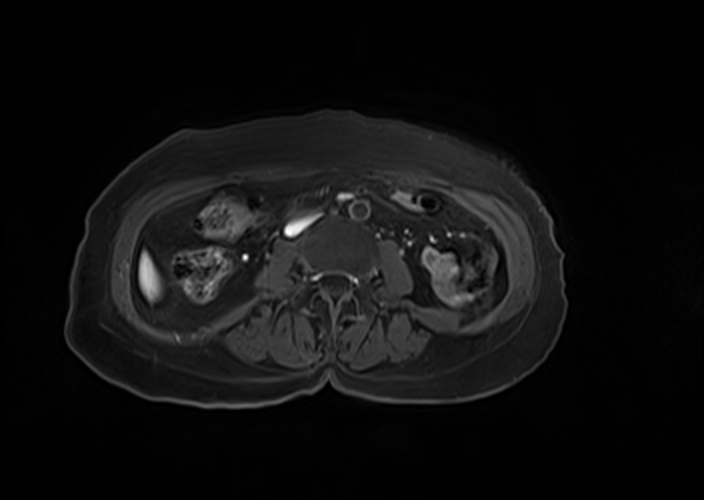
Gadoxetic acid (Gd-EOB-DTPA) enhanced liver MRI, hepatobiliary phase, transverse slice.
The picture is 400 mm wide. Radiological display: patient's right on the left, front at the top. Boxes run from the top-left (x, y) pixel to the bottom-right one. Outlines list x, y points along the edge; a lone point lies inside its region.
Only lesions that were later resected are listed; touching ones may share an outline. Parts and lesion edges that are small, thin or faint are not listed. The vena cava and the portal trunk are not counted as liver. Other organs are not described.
The liver is seen at outline 142,250 147,250 151,263 155,268 155,273 159,278 159,299 148,299 140,283 140,254.